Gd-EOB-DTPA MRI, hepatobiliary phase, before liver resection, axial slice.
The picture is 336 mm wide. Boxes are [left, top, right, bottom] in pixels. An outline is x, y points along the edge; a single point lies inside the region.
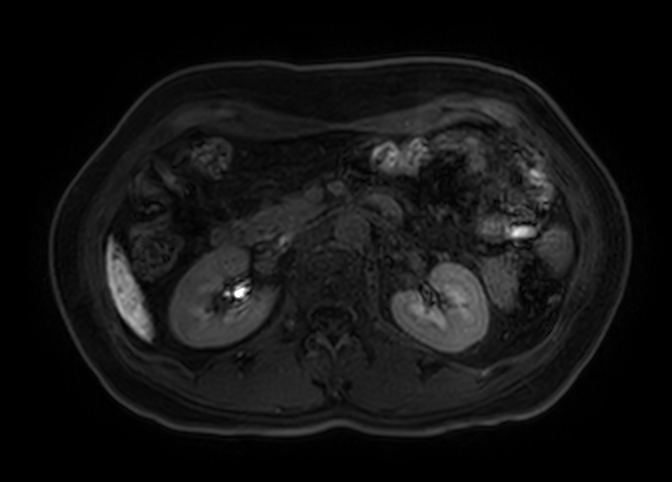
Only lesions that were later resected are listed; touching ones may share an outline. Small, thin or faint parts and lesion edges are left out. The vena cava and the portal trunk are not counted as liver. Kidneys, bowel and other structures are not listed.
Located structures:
- Liver: outline 110,248 113,248 113,251 123,260 127,273 137,290 143,313 147,318 147,335 138,333 118,309 108,277 108,250
No lesion that was later resected is cut by this slice.